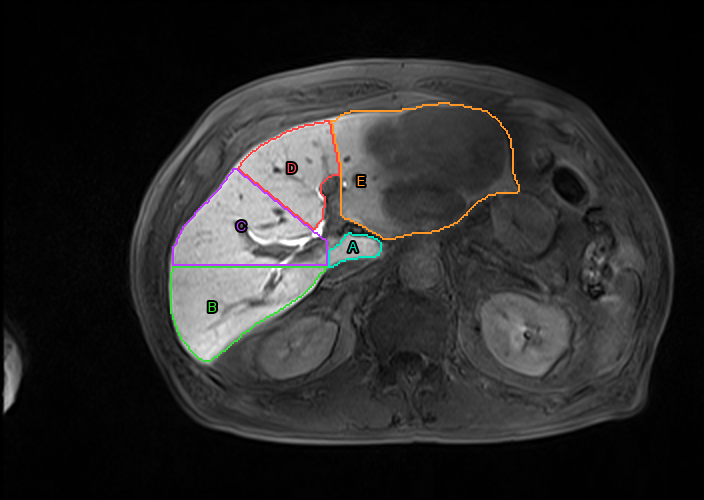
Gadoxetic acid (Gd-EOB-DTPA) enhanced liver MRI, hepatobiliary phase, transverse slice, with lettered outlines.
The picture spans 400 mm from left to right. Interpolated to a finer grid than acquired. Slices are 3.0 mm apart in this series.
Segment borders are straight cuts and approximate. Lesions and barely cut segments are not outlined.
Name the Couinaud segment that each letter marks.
A: segment I
B: segment VII
C: segment VIII
D: segment IV
E: segment III